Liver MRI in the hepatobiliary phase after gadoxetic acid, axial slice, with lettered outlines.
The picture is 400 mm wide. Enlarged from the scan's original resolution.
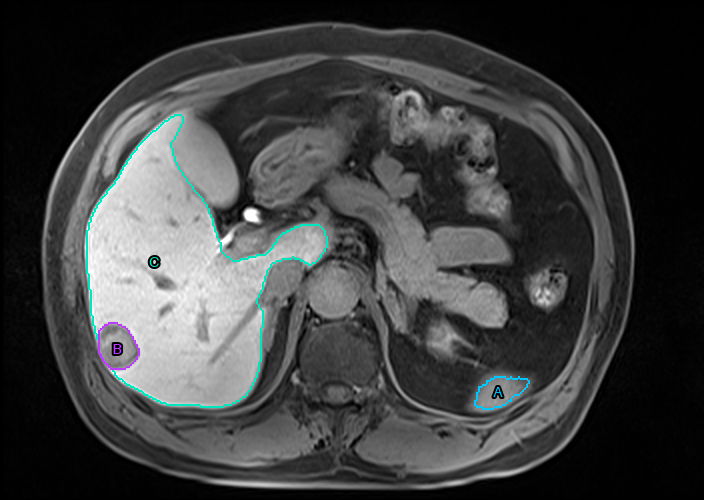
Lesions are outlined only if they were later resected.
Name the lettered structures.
A: spleen
B: hepatic lesion (later resected)
C: liver